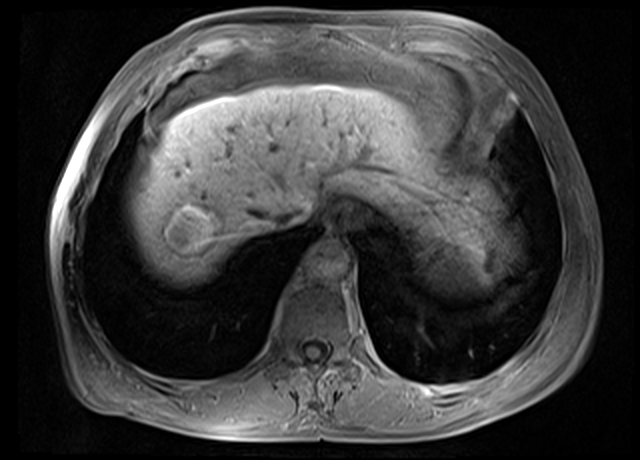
Preoperative liver MRI, hepatobiliary phase (gadoxetate), axial slice.
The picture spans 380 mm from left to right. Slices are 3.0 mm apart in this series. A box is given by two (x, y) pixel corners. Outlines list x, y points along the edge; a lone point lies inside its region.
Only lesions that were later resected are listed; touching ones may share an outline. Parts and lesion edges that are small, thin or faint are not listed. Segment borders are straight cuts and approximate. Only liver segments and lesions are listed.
On this slice:
- Segment 1: outline (306, 186) (315, 190) (315, 205) (305, 219) (298, 219) (298, 212) (288, 207) (288, 196) (294, 190)
- Segment 2: outline (324, 86) (365, 88) (397, 100) (413, 114) (444, 178) (475, 178) (499, 190) (519, 232) (519, 253) (501, 281) (486, 285) (476, 260) (459, 245) (400, 227) (381, 205) (349, 187) (316, 183)
- Segment 4: outline (268, 86) (323, 86) (323, 131) (315, 183) (311, 187) (298, 187) (289, 195) (264, 171) (218, 101) (218, 98) (241, 96)
- Segment 7: outline (142, 184) (216, 206) (267, 214) (269, 227) (236, 241) (213, 264) (207, 275) (191, 281) (178, 281) (158, 271) (148, 261) (140, 245) (132, 204)
- Segment 8: outline (212, 100) (221, 104) (263, 171) (287, 196) (287, 207) (283, 211) (256, 213) (216, 205) (144, 183) (152, 154) (158, 149) (170, 120) (188, 108)
- Liver lesion: outline (182, 202) (207, 204) (223, 216) (221, 235) (199, 257) (180, 257) (168, 249) (164, 241) (162, 226); lying in segment 7; longest diameter 38 mm here